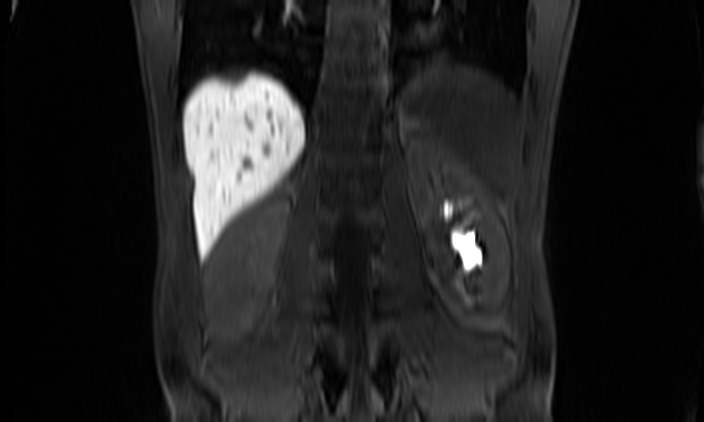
Gd-EOB-DTPA MRI, hepatobiliary phase, before liver resection, coronal reconstruction from the axial series.
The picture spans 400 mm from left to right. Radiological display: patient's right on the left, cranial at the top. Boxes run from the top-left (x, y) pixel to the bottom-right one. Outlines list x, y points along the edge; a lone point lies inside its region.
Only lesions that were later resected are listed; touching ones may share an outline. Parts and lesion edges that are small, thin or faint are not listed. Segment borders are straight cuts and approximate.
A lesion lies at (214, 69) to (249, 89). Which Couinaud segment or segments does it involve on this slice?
Segment VII.
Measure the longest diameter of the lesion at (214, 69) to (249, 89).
About 21 mm.
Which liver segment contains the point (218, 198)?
Segment VI (right posterior section, inferior).
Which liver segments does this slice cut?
Segments VI and VII.